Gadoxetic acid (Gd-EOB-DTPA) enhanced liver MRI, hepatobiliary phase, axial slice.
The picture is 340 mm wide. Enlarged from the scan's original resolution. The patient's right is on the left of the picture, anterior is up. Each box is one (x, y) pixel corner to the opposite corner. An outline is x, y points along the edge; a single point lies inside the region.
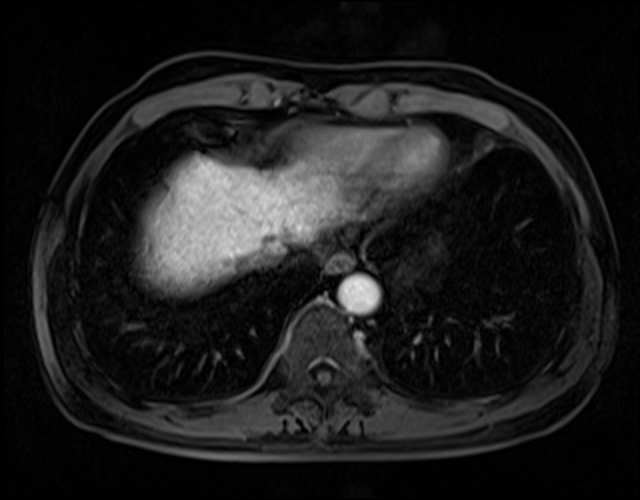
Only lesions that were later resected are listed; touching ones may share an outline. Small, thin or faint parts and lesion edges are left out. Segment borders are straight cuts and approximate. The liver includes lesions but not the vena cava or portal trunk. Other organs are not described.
The liver lies at outline 194,156 222,166 249,168 276,176 303,164 333,186 339,213 307,239 294,239 282,233 275,239 262,241 251,253 238,257 225,275 201,287 166,289 144,269 144,220 152,204 172,189 176,170.
This slice passes through no resected lesion.